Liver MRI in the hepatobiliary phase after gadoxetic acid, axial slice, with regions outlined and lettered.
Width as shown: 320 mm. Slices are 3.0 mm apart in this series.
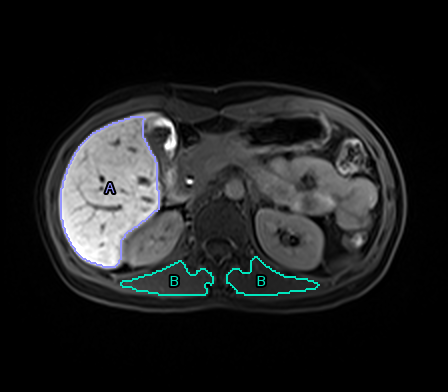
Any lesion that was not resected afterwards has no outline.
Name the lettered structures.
A: liver
B: paraspinal musculature